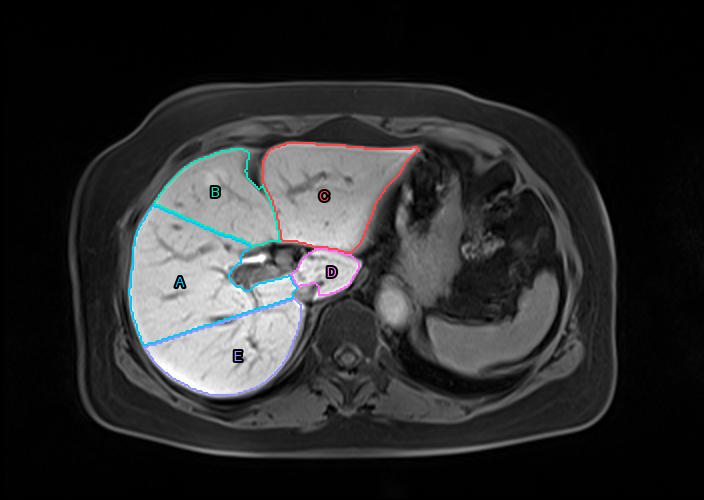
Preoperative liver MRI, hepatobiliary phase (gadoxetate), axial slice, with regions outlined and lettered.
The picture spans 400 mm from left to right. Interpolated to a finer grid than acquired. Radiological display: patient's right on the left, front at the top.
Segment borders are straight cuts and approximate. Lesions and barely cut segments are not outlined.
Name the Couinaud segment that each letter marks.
A: Couinaud segment V
B: Couinaud segment IV
C: Couinaud segment III
D: Couinaud segment I
E: Couinaud segment VI